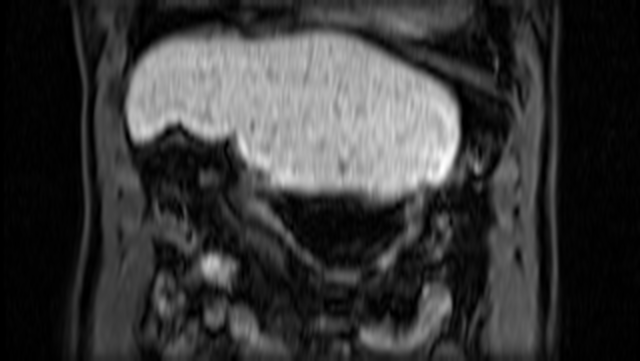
Hepatobiliary-phase MRI of the liver with Gd-EOB-DTPA, coronal reconstruction from the axial series.
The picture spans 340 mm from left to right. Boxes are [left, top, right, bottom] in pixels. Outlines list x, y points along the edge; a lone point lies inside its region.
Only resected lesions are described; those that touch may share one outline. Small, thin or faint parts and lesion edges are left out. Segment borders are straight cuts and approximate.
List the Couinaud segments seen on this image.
Segments II, III and IV.
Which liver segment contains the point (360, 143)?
Segment III.